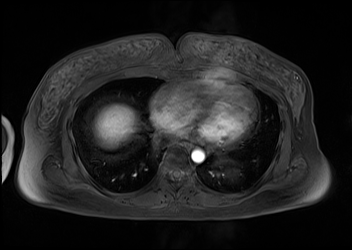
Liver MRI in the hepatobiliary phase after gadoxetic acid: 8 axial slices through the liver, ordered from head to feet.
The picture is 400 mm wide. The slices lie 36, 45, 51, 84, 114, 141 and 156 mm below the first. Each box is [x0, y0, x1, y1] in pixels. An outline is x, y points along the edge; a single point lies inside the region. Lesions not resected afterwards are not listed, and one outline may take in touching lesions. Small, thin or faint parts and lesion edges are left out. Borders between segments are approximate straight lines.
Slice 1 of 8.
Cuts segments VII and VIII.
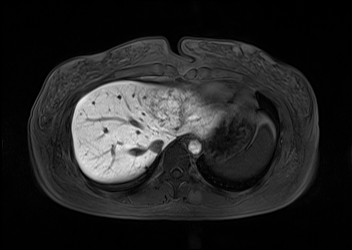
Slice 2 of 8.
Cuts segments I, II, IV, VII and VIII. Liver lesion at [147, 86, 194, 128], lying in segment II with extension into segment IV, measuring 56 mm on this slice.
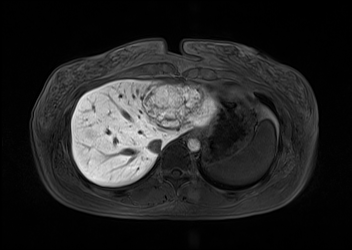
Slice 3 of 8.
Cuts segments I, II, IV, VII and VIII. Liver lesion at [144, 84, 206, 128], in segment II, partly also segment IV, longest diameter 72 mm here.
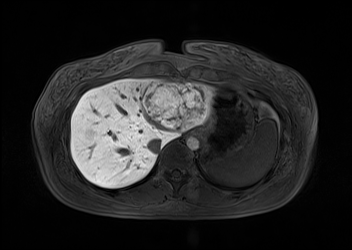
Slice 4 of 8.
Cuts segments I, II, IV, VII and VIII. Liver lesion at [143, 83, 211, 130], in segment II, partly also segment IV, longest diameter 80 mm here.
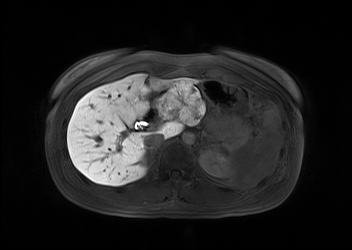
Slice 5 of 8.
Cuts the liver. Liver lesion at [157, 83, 205, 126], longest diameter 57 mm here.
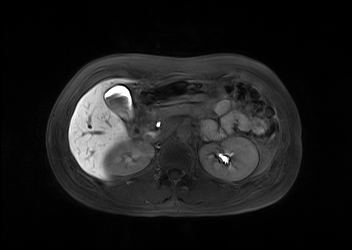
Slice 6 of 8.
Cuts segments IV, V and VI.
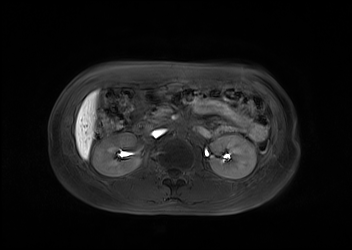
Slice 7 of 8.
Cuts the liver.
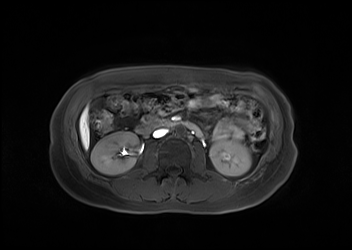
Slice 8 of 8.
Cuts the liver.
Overall: liver lesion, up to 82 mm across; later resected. Histology of the resected specimen: focal nodular hyperplasia.